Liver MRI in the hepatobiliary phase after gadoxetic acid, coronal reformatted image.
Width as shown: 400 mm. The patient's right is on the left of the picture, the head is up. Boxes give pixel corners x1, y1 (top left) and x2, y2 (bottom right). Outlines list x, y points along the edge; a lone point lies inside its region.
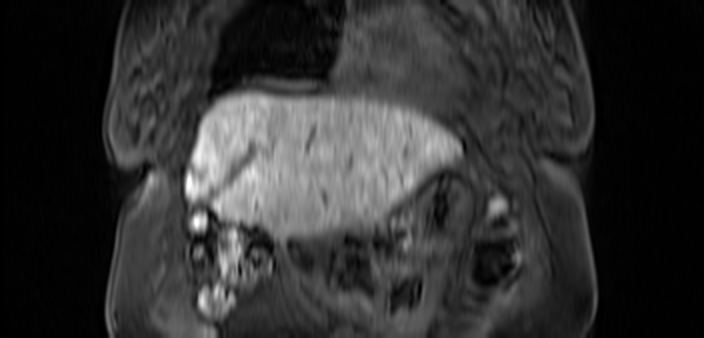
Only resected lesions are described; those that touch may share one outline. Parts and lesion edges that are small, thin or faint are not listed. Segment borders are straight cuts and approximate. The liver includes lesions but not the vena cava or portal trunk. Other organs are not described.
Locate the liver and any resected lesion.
The liver is seen at outline 240,85 273,95 378,95 424,106 455,133 463,157 453,159 454,168 433,173 386,221 303,231 290,242 277,242 266,226 219,221 210,200 189,205 184,194 184,170 200,117 223,90.
No lesion that was later resected is cut by this slice.